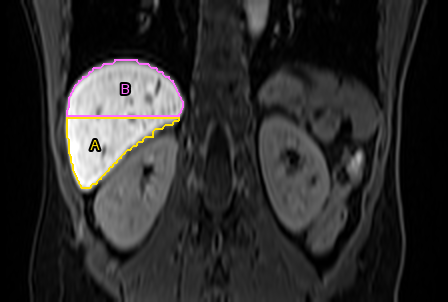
Gadoxetic acid (Gd-EOB-DTPA) enhanced liver MRI, hepatobiliary phase, coronal reformatted image, with regions outlined and lettered.
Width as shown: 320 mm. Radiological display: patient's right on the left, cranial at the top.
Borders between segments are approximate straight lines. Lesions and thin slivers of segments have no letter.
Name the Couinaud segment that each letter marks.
A: S6
B: S7